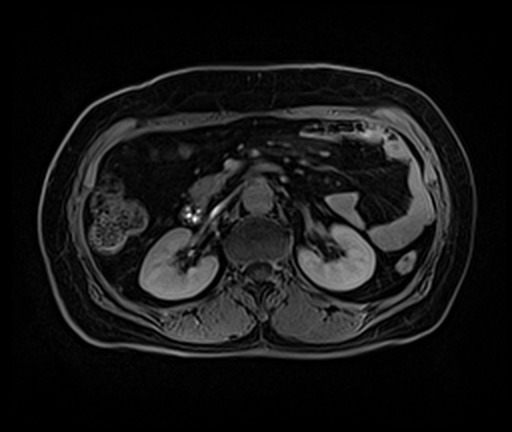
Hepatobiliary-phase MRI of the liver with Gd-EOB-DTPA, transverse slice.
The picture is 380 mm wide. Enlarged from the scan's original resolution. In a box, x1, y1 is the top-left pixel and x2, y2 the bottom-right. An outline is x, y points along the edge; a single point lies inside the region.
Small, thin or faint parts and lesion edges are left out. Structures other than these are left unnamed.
Right paraspinal muscle group: x1=164 y1=288 x2=253 y2=341. The left paraspinal muscle group is seen at x1=266 y1=286 x2=363 y2=341.